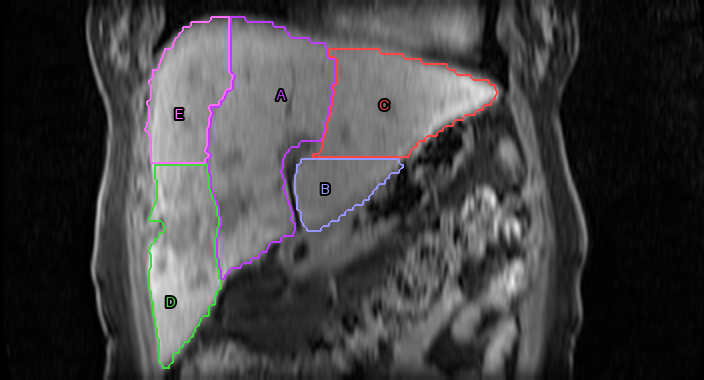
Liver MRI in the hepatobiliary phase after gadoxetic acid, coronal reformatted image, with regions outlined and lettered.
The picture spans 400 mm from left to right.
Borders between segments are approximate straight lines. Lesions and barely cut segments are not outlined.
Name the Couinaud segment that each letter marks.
A: segment IV
B: segment III
C: segment II
D: segment V
E: segment VIII